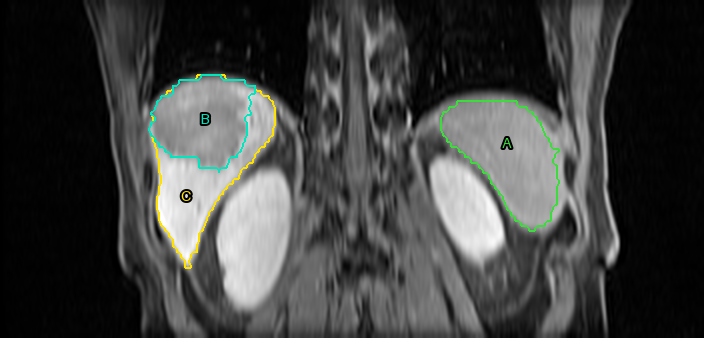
Gadoxetic acid (Gd-EOB-DTPA) enhanced liver MRI, hepatobiliary phase, coronal reformat, with lettered outlines.
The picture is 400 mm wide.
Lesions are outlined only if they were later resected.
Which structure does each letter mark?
A: spleen
B: lesion (later resected)
C: liver